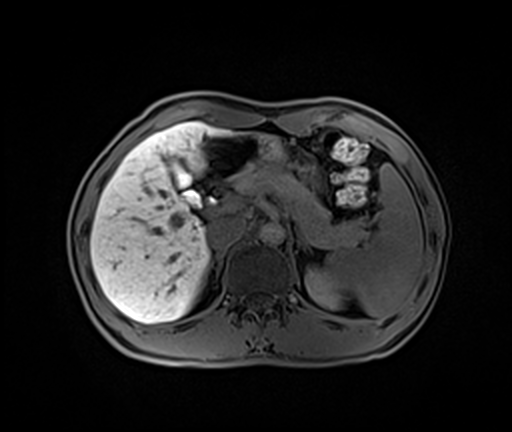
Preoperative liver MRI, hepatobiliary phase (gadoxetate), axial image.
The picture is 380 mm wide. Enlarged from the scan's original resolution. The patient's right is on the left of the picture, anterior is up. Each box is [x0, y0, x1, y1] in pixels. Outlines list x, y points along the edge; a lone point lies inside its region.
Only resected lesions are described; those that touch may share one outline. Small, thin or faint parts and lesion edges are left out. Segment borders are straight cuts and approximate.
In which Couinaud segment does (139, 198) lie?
S5.
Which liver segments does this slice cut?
S3, S4, S5 and S6.
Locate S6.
Outline 92,232 203,232 209,257 199,289 189,307 175,319 153,323 138,321 118,309 108,299 96,277 90,253.
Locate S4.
Outline 184,122 205,124 205,133 199,142 199,151 203,156 201,171 194,171 179,155 164,155 160,159 144,143 150,136.
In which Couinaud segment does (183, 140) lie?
S4.
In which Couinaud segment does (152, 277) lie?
S6.